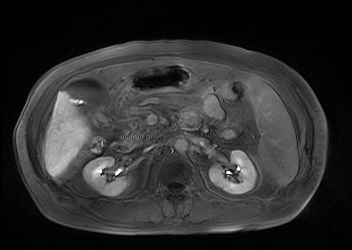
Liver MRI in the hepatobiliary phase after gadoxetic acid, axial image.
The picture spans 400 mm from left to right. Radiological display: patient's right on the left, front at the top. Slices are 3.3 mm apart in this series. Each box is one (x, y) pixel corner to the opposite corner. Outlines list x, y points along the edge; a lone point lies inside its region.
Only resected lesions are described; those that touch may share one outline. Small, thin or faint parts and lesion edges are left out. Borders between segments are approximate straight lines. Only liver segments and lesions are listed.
Findings:
- Segment V: outline 60,91 68,94 68,101 88,126 88,136 82,144 78,144 77,142 64,135 61,131 50,125 57,95
- Segment VI: outline 50,126 81,146 81,148 69,164 56,176 50,175 46,170 45,147
No lesion that was later resected is cut by this slice.